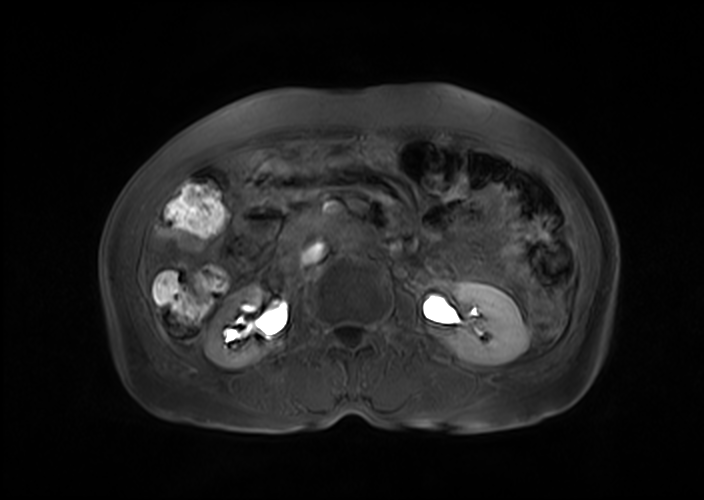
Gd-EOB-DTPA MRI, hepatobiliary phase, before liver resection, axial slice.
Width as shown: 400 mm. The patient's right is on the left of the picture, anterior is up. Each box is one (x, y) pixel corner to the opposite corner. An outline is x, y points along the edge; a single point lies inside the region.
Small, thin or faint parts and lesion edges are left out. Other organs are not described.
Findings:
- Right paraspinal musculature: (318, 382)
- Left paraspinal musculature: (417, 380)